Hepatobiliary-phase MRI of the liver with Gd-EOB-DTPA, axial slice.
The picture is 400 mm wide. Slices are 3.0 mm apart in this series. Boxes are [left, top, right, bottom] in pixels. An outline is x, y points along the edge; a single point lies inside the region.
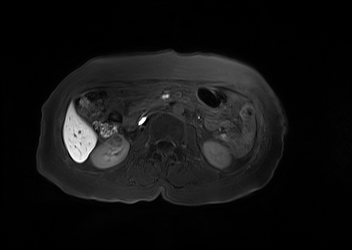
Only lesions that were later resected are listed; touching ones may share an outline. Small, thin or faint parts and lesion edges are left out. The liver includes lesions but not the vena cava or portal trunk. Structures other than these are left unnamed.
Findings:
- Liver: [63, 102, 96, 162]
- Right back muscle group (paraspinal): (146, 174)
- Left back muscle group (paraspinal): (180, 175)